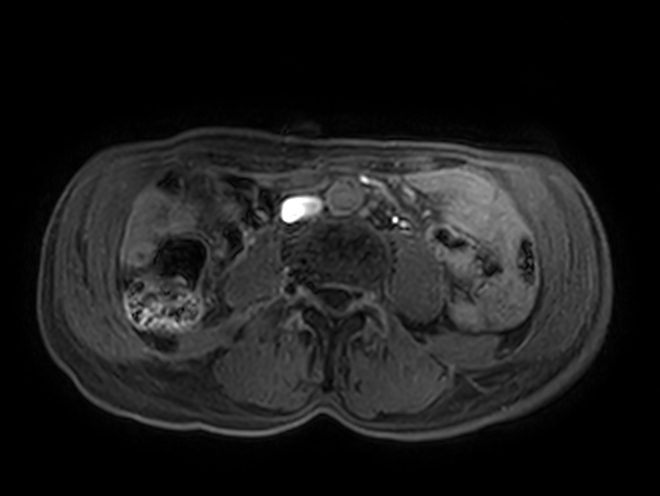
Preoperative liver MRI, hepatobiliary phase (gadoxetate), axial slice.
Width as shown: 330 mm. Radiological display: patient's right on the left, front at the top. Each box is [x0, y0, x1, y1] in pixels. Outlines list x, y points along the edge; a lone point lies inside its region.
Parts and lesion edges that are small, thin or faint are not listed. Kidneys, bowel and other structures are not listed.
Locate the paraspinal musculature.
The right paraspinal musculature occupies outline 260,316 272,326 283,326 301,353 309,358 305,366 307,379 293,382 293,389 305,394 305,401 291,411 244,401 216,377 224,356 244,341 248,328. The left paraspinal musculature lies at outline 386,322 403,328 415,347 439,364 443,385 415,409 362,417 350,405 350,394 359,392 362,383 354,379 354,372 362,358 378,357 372,344.